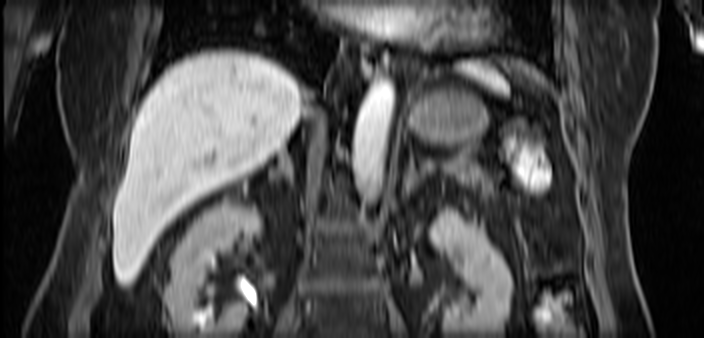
Hepatobiliary-phase MRI of the liver with Gd-EOB-DTPA, coronal reformat.
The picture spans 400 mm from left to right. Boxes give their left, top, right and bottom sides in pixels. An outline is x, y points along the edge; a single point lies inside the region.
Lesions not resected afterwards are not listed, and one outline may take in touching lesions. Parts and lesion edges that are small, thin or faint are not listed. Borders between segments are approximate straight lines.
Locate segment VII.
Outline (203, 53) (238, 53) (241, 58) (276, 63) (297, 80) (299, 114) (284, 147) (272, 153) (130, 152) (132, 122) (148, 91) (160, 83) (167, 69).
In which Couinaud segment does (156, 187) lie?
Segment VI.
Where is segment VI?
Outline (130, 153) (270, 153) (271, 157) (266, 163) (255, 165) (256, 173) (245, 173) (242, 179) (228, 179) (226, 184) (219, 184) (209, 194) (201, 194) (186, 210) (181, 210) (159, 233) (133, 283) (117, 284) (112, 217).
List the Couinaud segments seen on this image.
Segments II, VI and VII.
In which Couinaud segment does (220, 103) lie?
Segment VII.